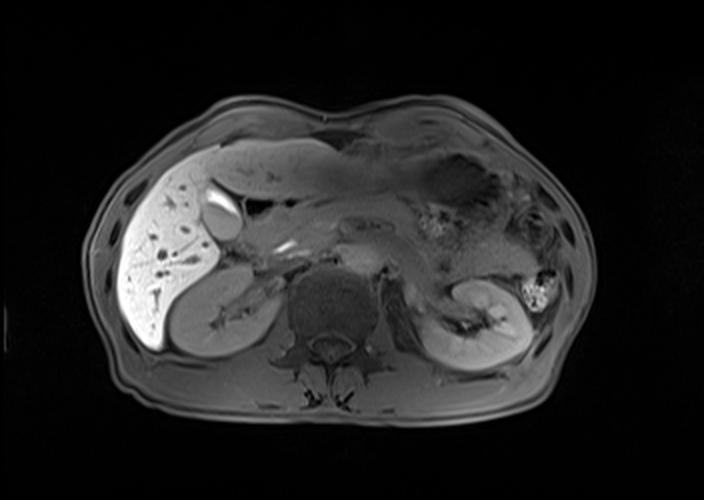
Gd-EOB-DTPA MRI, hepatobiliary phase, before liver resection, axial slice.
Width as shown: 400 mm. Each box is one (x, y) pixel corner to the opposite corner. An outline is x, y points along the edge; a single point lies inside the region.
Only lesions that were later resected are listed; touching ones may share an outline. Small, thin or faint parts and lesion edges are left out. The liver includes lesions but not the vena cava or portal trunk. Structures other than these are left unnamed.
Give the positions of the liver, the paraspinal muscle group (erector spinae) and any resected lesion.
The liver lies at outline 280,138 313,138 393,173 367,189 329,197 236,193 219,179 208,177 197,188 197,205 201,227 219,250 219,259 209,273 192,281 169,304 163,320 163,349 146,347 130,329 116,297 122,234 138,206 174,164 196,150 216,142 231,146 234,142. The right paraspinal muscle group (erector spinae) occupies (162, 362) to (323, 407). The left paraspinal muscle group (erector spinae) is seen at (336, 366) to (505, 411).
No lesion that was later resected is cut by this slice.